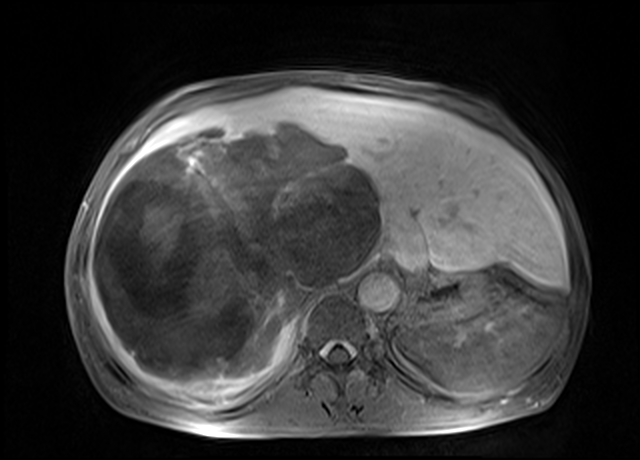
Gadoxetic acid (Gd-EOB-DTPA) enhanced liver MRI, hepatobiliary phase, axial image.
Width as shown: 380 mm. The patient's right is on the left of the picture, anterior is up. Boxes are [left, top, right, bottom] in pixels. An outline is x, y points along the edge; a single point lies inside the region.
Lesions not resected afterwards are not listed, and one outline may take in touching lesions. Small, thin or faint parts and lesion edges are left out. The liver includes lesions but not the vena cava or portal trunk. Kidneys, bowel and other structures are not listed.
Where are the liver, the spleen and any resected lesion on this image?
The liver occupies outline 284,86 429,102 463,112 501,134 527,156 559,204 571,291 557,283 534,283 501,259 463,269 432,263 408,271 390,253 316,297 275,369 249,387 211,397 178,397 136,377 108,347 88,291 94,216 116,168 138,142 176,118 246,92. The spleen occupies outline 536,306 563,306 565,315 561,331 551,344 549,353 527,375 497,389 462,389 442,383 424,373 398,345 398,340 406,332 424,326 451,322 458,330 489,330 519,318. Focal liver lesion: outline 276,122 349,150 347,161 379,192 381,245 283,326 265,371 223,389 160,381 118,345 92,281 112,186 196,126 223,126 231,140 273,132, 180 mm across on this slice, hypointense to the surrounding liver.